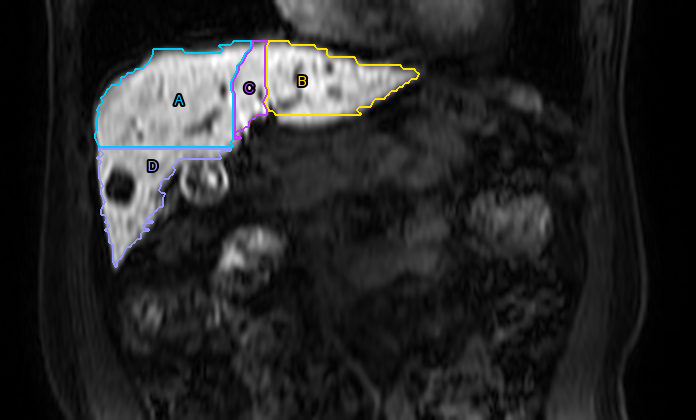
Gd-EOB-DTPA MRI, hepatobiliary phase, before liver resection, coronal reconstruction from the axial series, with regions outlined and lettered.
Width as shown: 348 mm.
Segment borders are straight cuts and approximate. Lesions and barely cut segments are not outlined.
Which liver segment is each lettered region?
A: segment VIII
B: segment II
C: segment IV
D: segment V